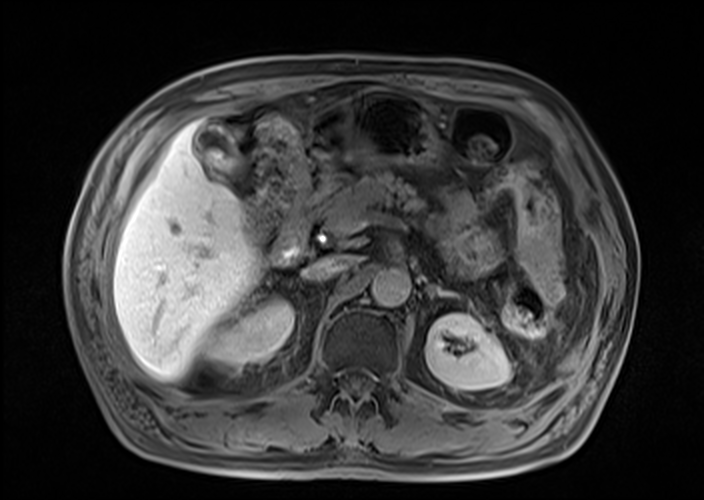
Gadoxetic acid (Gd-EOB-DTPA) enhanced liver MRI, hepatobiliary phase, transverse slice.
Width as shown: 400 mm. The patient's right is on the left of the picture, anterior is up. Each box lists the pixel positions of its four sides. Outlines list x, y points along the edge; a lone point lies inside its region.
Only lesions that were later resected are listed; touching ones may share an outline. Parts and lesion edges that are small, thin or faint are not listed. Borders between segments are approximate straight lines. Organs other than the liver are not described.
S5 is seen at outline (186, 128) (191, 128) (191, 153) (205, 177) (229, 190) (239, 202) (243, 235) (253, 252) (251, 277) (249, 281) (114, 281) (124, 230) (176, 136). S6 lies at outline (114, 282) (249, 283) (201, 334) (185, 371) (171, 381) (162, 381) (150, 375) (132, 353) (116, 313).